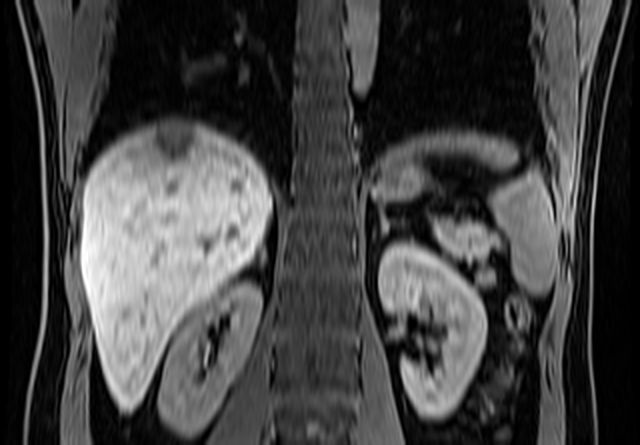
Gadoxetic acid (Gd-EOB-DTPA) enhanced liver MRI, hepatobiliary phase, coronal reformat.
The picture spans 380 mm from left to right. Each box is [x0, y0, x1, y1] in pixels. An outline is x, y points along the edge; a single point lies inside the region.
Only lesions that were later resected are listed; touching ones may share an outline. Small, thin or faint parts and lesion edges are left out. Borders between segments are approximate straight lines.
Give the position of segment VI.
Outline 82,238 259,238 248,262 224,282 219,282 209,297 193,302 187,312 181,314 163,345 143,398 134,409 120,408 102,367 82,271.
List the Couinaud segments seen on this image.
Segments VI and VII.
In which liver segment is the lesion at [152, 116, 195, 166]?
Segment VII.
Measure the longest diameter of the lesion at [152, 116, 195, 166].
About 31 mm.
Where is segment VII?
[82, 116, 271, 237].
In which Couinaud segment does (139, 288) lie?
Segment VI.